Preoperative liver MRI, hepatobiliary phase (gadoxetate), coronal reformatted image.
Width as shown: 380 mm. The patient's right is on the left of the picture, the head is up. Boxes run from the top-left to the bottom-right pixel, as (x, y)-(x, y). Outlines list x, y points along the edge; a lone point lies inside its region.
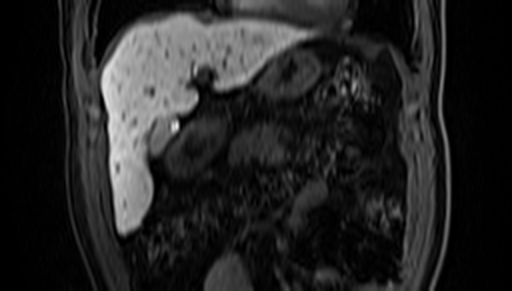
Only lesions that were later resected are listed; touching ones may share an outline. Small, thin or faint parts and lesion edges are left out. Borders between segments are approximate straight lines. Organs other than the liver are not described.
Segment II: (208, 16)-(321, 68). Segment III is seen at (214, 69)-(257, 88). Segment IV is seen at (144, 12)-(223, 120). Segment V is seen at (106, 105)-(153, 233). Segment VIII lies at outline (141, 20) (143, 83) (149, 104) (106, 104) (102, 91) (102, 73) (124, 33).